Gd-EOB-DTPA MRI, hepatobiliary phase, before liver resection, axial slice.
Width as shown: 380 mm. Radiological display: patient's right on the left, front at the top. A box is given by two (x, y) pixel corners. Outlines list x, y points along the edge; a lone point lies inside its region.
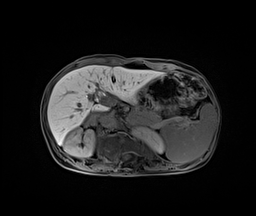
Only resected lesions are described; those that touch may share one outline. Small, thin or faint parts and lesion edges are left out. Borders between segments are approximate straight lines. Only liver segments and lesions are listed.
S1 lies at outline (97, 105) (101, 105) (102, 106) (104, 106) (105, 107) (106, 107) (107, 108) (107, 109) (106, 109) (105, 110) (99, 110) (98, 109) (96, 109) (95, 108) (96, 107) (96, 106). S3 lies at outline (115, 67) (122, 67) (133, 70) (151, 70) (161, 72) (162, 75) (156, 76) (142, 85) (135, 93) (134, 102) (130, 102) (120, 98) (114, 93) (114, 83) (116, 81) (114, 75). S4 is seen at outline (91, 65) (101, 65) (113, 68) (113, 74) (111, 76) (111, 81) (113, 83) (113, 93) (105, 90) (98, 83) (95, 82) (87, 66). S5 lies at outline (83, 67) (87, 67) (95, 83) (94, 91) (89, 93) (87, 98) (93, 105) (96, 105) (94, 108) (90, 109) (88, 111) (53, 91) (55, 85) (62, 77) (74, 70). S6 occupies outline (52, 91) (88, 112) (78, 125) (75, 126) (65, 134) (60, 144) (57, 142) (54, 137) (48, 121) (48, 106).